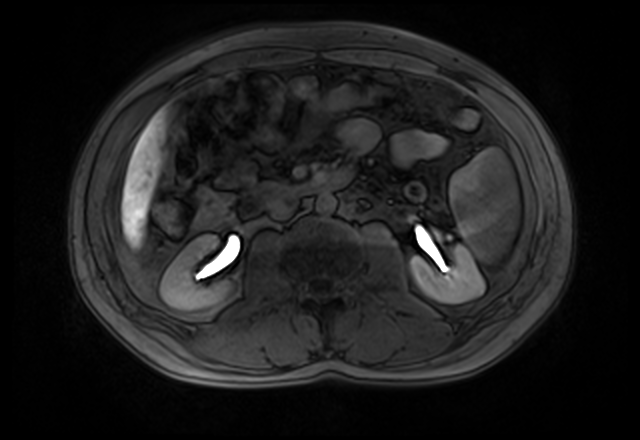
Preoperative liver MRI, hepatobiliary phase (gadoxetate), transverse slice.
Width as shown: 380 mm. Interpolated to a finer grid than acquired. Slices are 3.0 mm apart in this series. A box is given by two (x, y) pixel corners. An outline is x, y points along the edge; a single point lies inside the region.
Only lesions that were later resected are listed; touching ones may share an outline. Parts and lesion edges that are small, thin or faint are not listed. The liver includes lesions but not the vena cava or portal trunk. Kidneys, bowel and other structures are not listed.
Liver: outline (156, 114) (161, 116) (163, 124) (163, 135) (157, 146) (157, 173) (151, 186) (141, 226) (141, 237) (137, 243) (132, 243) (124, 231) (122, 219) (124, 188) (134, 150) (146, 126). The spleen occupies (448, 146)-(519, 265). The right back muscle group (paraspinal) is seen at (196, 312)-(321, 369). The left back muscle group (paraspinal) lies at (334, 308)-(455, 361).
No resected lesion lies on this slice.